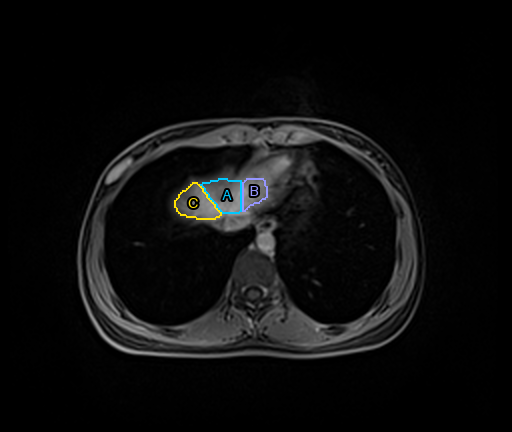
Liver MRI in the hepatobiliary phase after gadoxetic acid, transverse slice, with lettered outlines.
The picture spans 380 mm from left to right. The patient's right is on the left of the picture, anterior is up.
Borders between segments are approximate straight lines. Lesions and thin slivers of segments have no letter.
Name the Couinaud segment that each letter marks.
A: Couinaud segment IV
B: Couinaud segment II
C: Couinaud segment VIII